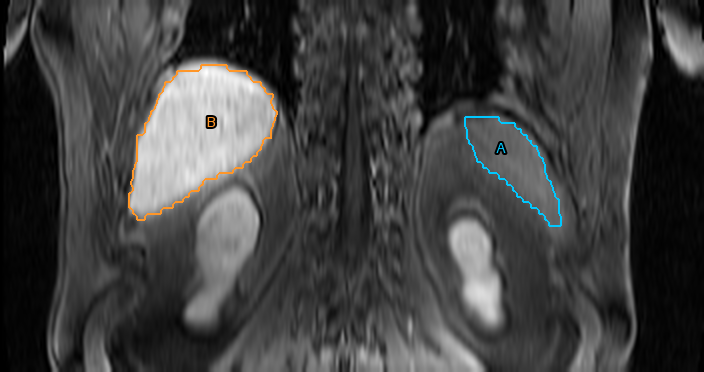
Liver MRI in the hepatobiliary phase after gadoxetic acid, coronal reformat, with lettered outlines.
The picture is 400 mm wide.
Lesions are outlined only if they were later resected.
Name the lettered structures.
A: spleen
B: liver